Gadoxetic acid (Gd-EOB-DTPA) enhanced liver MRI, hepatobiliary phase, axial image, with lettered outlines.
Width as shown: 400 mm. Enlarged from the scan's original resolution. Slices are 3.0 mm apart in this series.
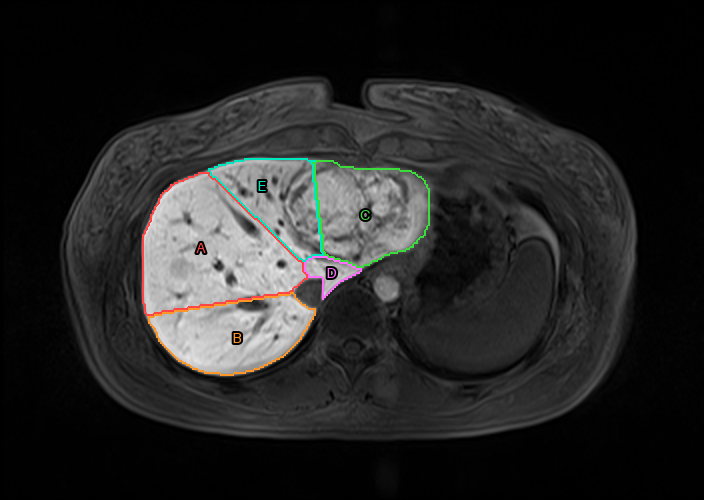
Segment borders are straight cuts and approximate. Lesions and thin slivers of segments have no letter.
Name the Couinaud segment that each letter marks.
A: segment VIII
B: segment VII
C: segment II
D: segment I
E: segment IV